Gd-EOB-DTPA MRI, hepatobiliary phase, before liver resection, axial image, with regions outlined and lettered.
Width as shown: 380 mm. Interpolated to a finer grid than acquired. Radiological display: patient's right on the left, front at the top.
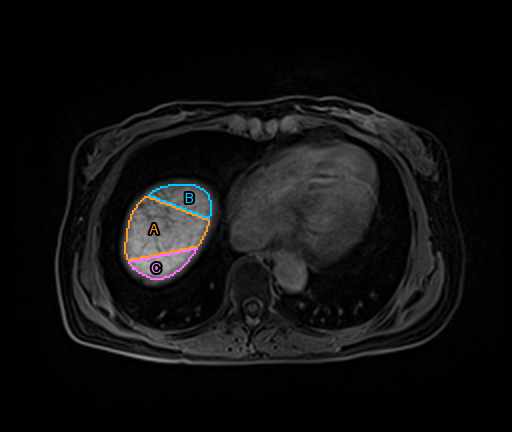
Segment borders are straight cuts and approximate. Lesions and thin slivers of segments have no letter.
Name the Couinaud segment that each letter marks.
A: segment VIII (right anterior section, superior)
B: segment IV (left medial section)
C: segment VII (right posterior section, superior)